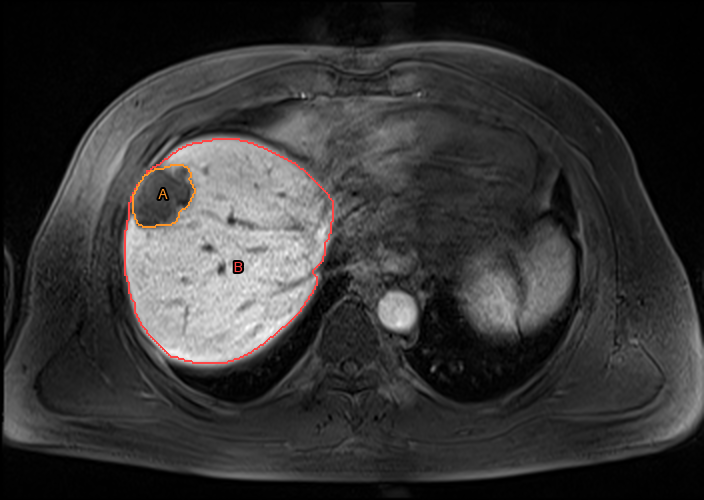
Gd-EOB-DTPA MRI, hepatobiliary phase, before liver resection, transverse slice, with regions outlined and lettered.
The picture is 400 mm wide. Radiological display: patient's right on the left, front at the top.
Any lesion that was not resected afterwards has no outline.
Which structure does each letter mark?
A: liver lesion (later resected)
B: liver